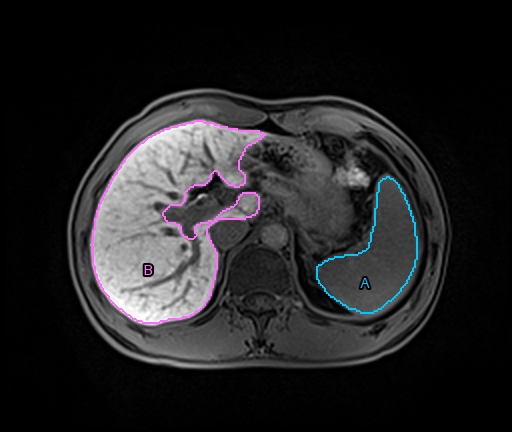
Gd-EOB-DTPA MRI, hepatobiliary phase, before liver resection, transverse slice, with lettered outlines.
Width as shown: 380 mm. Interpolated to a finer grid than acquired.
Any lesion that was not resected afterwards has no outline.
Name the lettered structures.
A: spleen
B: liver